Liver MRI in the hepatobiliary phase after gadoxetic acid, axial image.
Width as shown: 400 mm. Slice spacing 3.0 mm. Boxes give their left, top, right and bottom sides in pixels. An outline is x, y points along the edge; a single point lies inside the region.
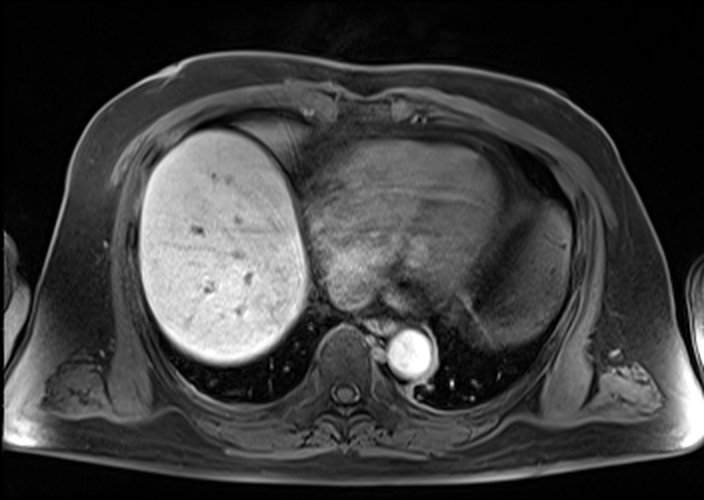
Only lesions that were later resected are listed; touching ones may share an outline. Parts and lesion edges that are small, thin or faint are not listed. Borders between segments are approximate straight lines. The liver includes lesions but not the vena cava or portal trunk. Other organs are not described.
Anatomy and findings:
- Liver: left=140, top=132, right=305, bottom=363
No lesion that was later resected is cut by this slice.